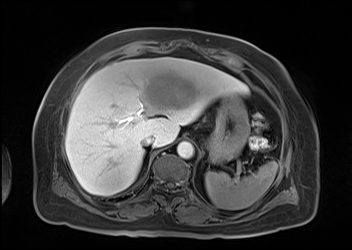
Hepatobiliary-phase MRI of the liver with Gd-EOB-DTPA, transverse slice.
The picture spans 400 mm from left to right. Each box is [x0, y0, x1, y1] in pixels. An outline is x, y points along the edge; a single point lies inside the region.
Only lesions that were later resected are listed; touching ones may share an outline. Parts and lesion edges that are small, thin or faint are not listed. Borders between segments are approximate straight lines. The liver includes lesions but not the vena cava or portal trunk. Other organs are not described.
The liver lies at outline 162,57 211,66 246,84 248,93 231,93 213,99 192,122 178,125 179,130 169,143 153,147 156,138 148,134 139,142 144,149 139,172 125,189 107,195 88,191 75,176 66,152 68,119 77,95 96,71 109,64 129,59. The spleen occupies [206, 163, 276, 208]. The hepatic lesion is seen at [144, 70, 196, 109], lying in segment II, longest diameter 61 mm here, hypointense to the surrounding liver.